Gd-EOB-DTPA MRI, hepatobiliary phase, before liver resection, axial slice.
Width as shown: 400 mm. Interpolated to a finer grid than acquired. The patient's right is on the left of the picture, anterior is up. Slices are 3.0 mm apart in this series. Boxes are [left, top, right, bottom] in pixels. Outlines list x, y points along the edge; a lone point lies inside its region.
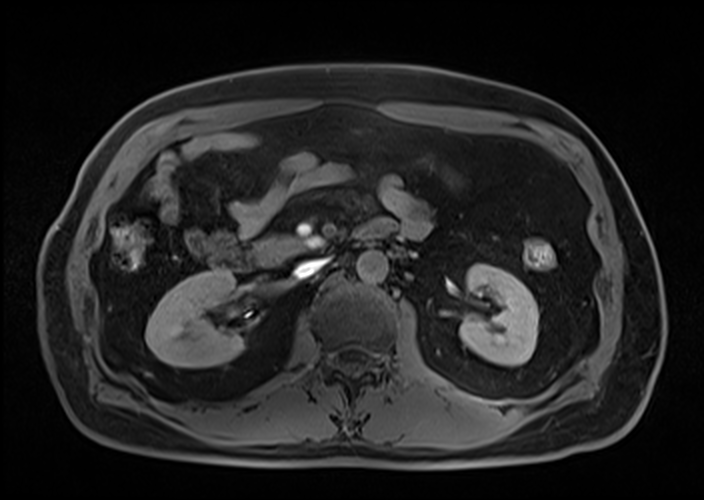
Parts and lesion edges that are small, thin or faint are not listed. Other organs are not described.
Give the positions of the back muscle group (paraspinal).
The right back muscle group (paraspinal) lies at outline 288,388 301,388 308,396 314,388 339,390 341,409 331,416 335,426 331,437 236,439 206,433 198,429 192,421 194,414 206,410 253,410 270,396. Left back muscle group (paraspinal): outline 410,386 427,388 446,400 471,400 493,406 507,416 507,421 489,437 455,445 408,445 364,437 364,420 356,409 362,394 374,388 401,390.